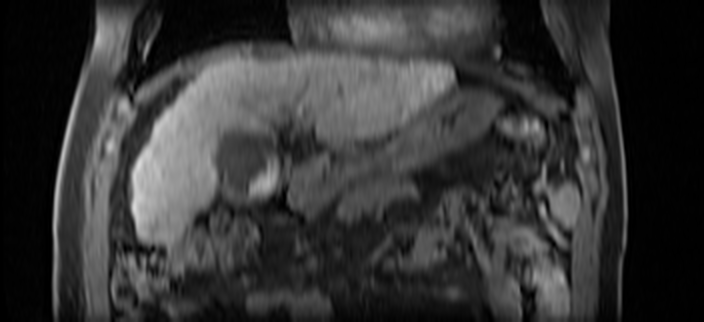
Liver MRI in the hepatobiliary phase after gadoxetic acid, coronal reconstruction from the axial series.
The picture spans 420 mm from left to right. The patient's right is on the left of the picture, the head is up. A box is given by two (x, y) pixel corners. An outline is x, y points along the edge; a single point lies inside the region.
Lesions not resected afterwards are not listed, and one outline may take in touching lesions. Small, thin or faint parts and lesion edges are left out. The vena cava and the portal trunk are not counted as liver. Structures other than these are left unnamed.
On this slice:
- Liver: outline (215, 55) (392, 55) (452, 65) (455, 79) (442, 95) (401, 115) (398, 125) (350, 145) (327, 145) (314, 130) (295, 130) (288, 120) (269, 120) (266, 130) (229, 130) (217, 137) (213, 152) (211, 204) (201, 205) (183, 230) (138, 235) (130, 174) (136, 157) (166, 106)
- Spleen: (552, 186)-(575, 225)
This slice passes through no resected lesion.